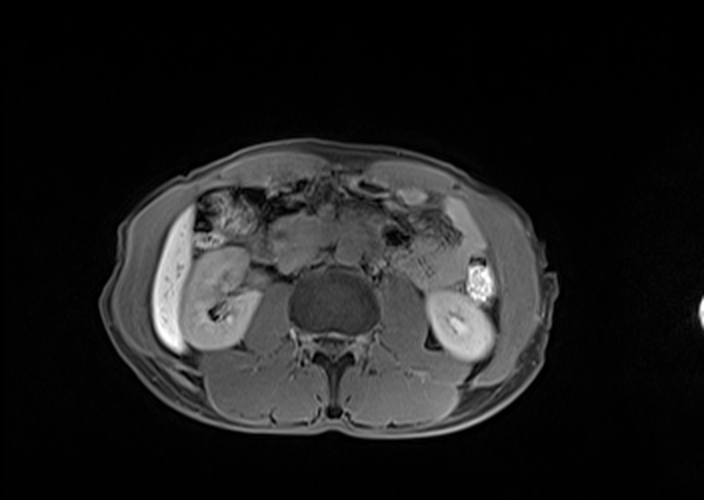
Preoperative liver MRI, hepatobiliary phase (gadoxetate), axial slice.
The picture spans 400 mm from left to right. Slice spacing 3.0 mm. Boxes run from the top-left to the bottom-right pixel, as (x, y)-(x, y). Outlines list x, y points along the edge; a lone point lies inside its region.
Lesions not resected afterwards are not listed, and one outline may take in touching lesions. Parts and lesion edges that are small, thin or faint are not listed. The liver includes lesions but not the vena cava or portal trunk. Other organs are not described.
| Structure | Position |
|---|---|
| liver | outline (188, 210) (191, 212) (189, 263) (177, 302) (177, 327) (183, 345) (181, 349) (174, 349) (162, 339) (156, 327) (154, 286) (168, 236) (178, 218) |
| right paraspinal musculature | (297, 398) |
| left paraspinal musculature | outline (378, 352) (393, 358) (406, 378) (425, 376) (432, 380) (449, 380) (453, 390) (449, 415) (441, 421) (423, 425) (358, 425) (348, 409) (342, 378) (354, 370) (377, 378) |